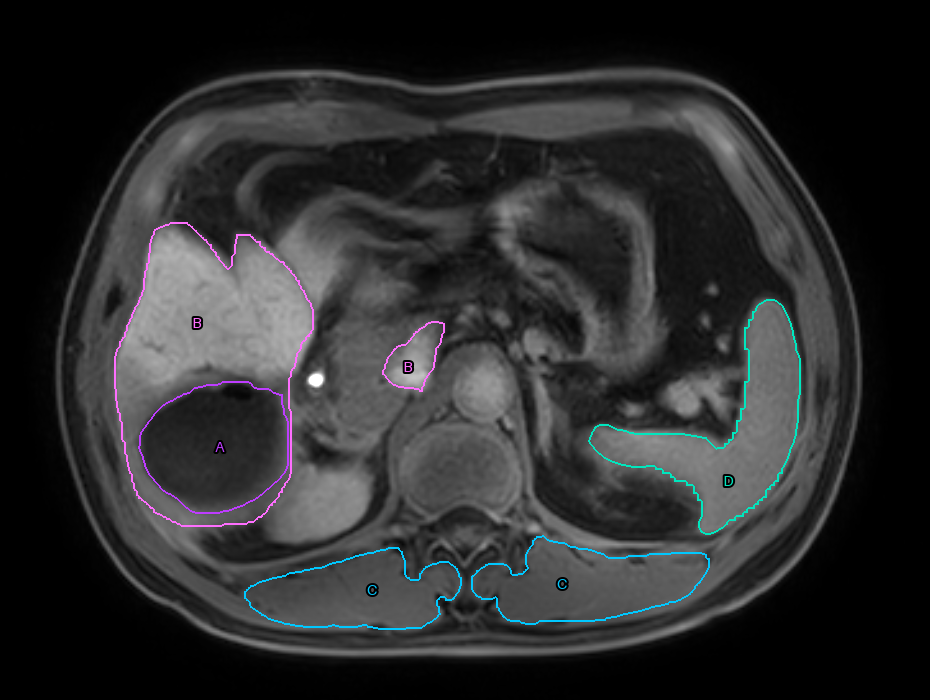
Preoperative liver MRI, hepatobiliary phase (gadoxetate), transverse slice, with lettered outlines.
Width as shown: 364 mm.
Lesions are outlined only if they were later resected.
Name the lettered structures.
A: liver lesion (later resected)
B: liver
C: paraspinal muscle group
D: spleen